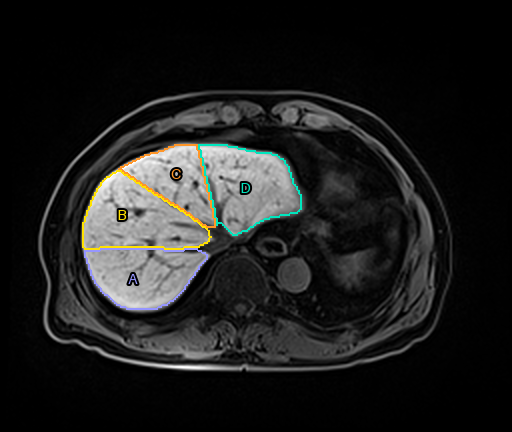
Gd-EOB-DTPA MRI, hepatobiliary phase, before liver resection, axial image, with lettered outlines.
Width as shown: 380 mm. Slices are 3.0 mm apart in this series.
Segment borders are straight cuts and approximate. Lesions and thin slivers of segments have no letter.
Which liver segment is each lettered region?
A: segment VII (right posterior section, superior)
B: segment VIII (right anterior section, superior)
C: segment IV (left medial section)
D: segment II (left lateral section, superior)